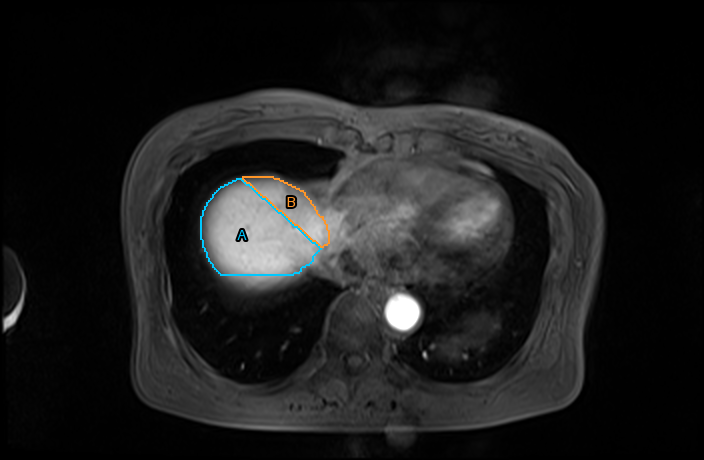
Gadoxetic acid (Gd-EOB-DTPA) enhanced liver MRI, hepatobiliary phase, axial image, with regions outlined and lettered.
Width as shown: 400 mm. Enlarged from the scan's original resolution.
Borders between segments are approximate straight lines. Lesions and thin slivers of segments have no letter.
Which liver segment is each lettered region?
A: segment 8
B: segment 4